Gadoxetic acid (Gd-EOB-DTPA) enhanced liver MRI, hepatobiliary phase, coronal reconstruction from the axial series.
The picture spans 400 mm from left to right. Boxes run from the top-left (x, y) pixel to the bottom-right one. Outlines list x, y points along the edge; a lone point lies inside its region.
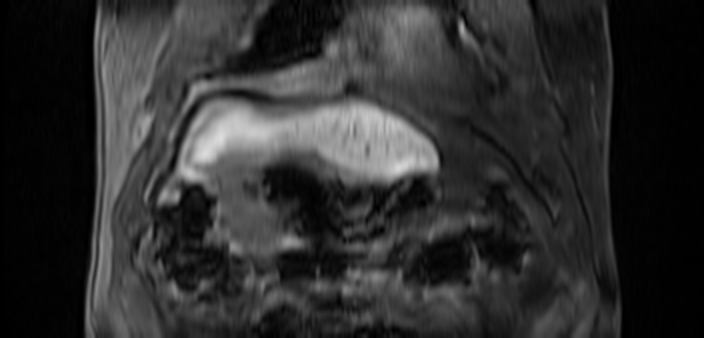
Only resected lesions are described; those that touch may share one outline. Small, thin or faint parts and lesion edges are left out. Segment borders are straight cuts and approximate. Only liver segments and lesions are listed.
{"S2": "outline 343,100 372,100 375,106 384,106 395,116 404,116 415,131 307,131 302,125 314,111 324,111 326,106 340,106", "S3": "outline 314,132 420,132 439,149 439,172 407,173 404,179 361,179 358,173 327,168 314,157 320,151 312,141", "S4": "outline 225,111 313,111 301,125 307,132 313,132 311,141 319,151 313,157 273,157 270,163 215,163 212,168 185,168 196,151 192,138 204,137 209,127 218,125 216,117"}
No resected lesion lies on this slice.